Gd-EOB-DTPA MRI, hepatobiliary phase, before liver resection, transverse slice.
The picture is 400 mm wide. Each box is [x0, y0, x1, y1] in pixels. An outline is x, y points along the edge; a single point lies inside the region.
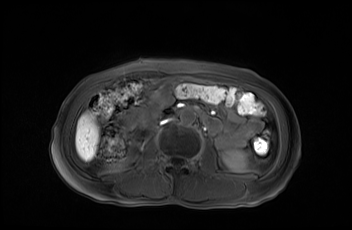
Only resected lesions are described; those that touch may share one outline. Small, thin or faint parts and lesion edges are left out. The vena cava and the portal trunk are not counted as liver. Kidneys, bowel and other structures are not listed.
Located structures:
- Liver: outline 85,112 90,113 98,129 94,155 90,160 84,160 81,158 76,149 77,123 81,115
- Right back muscle group (paraspinal): (137, 184)
- Left back muscle group (paraspinal): outline 186,177 207,177 227,181 231,180 241,183 244,186 244,191 240,195 232,198 189,199 183,197 179,189 179,182
This slice passes through no resected lesion.